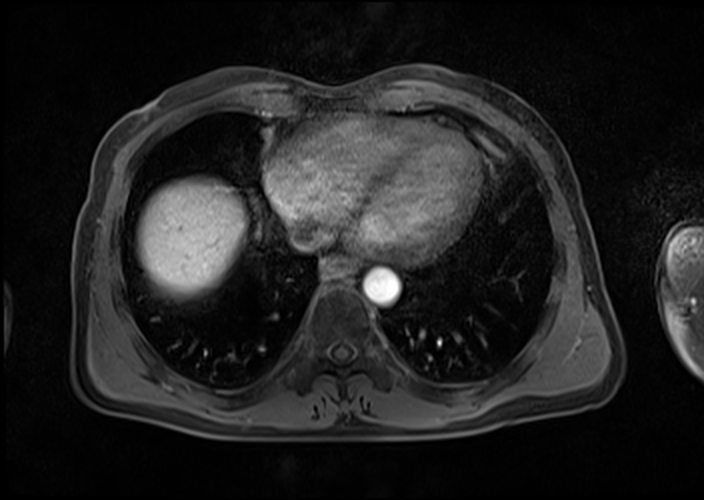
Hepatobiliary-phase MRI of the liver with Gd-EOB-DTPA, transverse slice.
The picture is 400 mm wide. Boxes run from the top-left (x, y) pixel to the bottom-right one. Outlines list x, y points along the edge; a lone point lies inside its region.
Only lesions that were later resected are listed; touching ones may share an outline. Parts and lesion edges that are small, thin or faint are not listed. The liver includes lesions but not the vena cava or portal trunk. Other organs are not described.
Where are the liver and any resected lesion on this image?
The liver lies at outline 198,178 213,180 231,190 233,201 245,212 245,229 227,269 207,291 176,293 162,289 158,280 142,265 136,249 138,220 144,202 164,186.
No lesion that was later resected is cut by this slice.